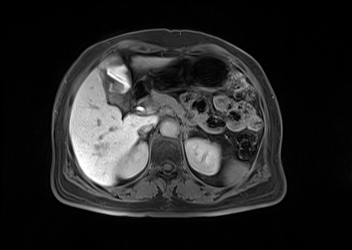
Gadoxetic acid (Gd-EOB-DTPA) enhanced liver MRI, hepatobiliary phase, axial slice.
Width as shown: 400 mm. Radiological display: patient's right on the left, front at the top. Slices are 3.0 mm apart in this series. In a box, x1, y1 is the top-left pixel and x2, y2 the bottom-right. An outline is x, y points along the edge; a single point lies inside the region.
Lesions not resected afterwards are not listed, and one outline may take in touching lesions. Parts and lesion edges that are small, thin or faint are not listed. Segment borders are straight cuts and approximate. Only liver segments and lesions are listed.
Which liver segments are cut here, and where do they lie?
Segment I (caudate lobe) occupies outline 151,115 157,115 157,122 156,123 156,124 142,125 140,117 145,117 146,116 150,116. Segment III (left lateral section, inferior) occupies outline 137,56 141,56 142,57 164,57 165,58 174,58 168,64 162,67 134,69 132,67 132,58. Segment IV (left medial section) is seen at outline 105,59 109,60 111,62 108,65 107,67 106,67 100,71 99,77 99,76 97,74 94,73 92,71 96,67 97,67 98,65 101,62 102,62. Segment V (right anterior section, inferior): outline 91,71 100,79 108,105 116,107 120,111 121,119 127,115 138,116 141,123 139,128 69,129 72,104 77,90. Segment VI (right posterior section, inferior) is seen at outline 101,129 137,129 138,139 129,152 117,164 115,182 111,185 98,184 83,172 76,159 71,136 69,134 69,130.